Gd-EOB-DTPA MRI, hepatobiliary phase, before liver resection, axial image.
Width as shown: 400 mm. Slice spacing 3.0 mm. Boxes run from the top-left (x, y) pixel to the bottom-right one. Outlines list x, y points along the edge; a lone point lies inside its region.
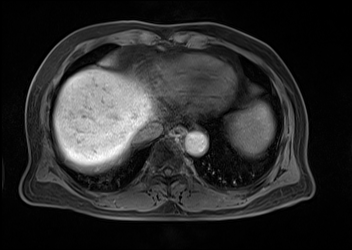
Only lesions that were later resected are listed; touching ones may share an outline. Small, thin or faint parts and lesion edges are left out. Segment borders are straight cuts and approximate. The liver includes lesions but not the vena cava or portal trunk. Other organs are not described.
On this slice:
- Liver: outline 87,69 99,69 111,73 124,81 129,86 141,91 150,105 148,120 138,128 128,148 112,161 89,168 74,164 63,156 56,141 54,129 55,106 65,82 77,73
This slice passes through no resected lesion.